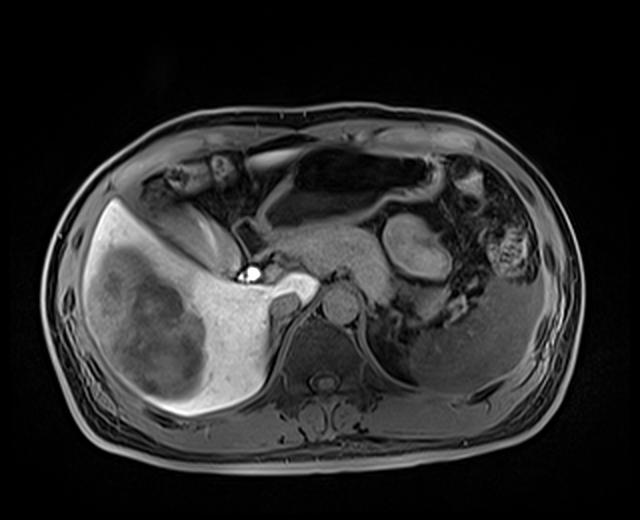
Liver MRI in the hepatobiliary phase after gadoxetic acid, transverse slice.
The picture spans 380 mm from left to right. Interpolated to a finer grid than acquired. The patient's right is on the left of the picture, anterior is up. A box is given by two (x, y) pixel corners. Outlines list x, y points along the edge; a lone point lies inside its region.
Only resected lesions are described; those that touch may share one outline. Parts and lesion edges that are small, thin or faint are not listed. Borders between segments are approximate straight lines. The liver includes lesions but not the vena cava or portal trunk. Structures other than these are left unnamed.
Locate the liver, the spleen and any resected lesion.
Liver: outline (110, 202) (117, 202) (168, 250) (222, 280) (271, 288) (282, 278) (297, 272) (307, 274) (317, 282) (307, 301) (302, 301) (295, 293) (274, 295) (269, 300) (265, 310) (263, 381) (255, 393) (219, 409) (184, 415) (156, 405) (116, 377) (98, 349) (86, 321) (84, 305) (84, 274) (94, 232) and outline (276, 150) (291, 150) (291, 155) (288, 155) (281, 161) (270, 163) (269, 165) (258, 165) (257, 163) (254, 163) (254, 158) (256, 156) (265, 154) (266, 152) (275, 152). The spleen occupies outline (494, 276) (511, 284) (511, 305) (503, 327) (481, 363) (455, 377) (426, 377) (414, 371) (412, 356) (422, 332) (453, 332) (456, 326) (467, 324) (480, 292). Lesion: outline (118, 244) (139, 246) (153, 260) (162, 276) (175, 280) (185, 307) (203, 320) (207, 334) (203, 349) (209, 354) (205, 385) (187, 403) (158, 403) (138, 393) (137, 389) (116, 377) (98, 349) (86, 317) (88, 288) (98, 256), in segments V and VI, 103 mm across on this slice, hypointense relative to the liver.